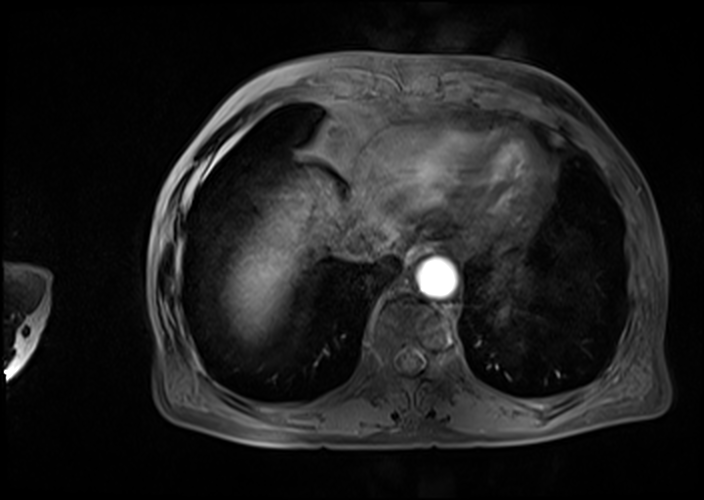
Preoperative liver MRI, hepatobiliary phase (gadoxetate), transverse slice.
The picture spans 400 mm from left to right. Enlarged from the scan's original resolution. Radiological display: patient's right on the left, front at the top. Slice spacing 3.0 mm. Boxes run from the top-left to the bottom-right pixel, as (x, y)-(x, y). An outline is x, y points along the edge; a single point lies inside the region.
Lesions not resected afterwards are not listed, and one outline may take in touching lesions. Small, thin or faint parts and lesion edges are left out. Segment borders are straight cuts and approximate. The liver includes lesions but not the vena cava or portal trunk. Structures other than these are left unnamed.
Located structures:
- Liver: outline (286, 206) (305, 212) (303, 235) (289, 256) (291, 267) (275, 307) (257, 329) (242, 333) (226, 313) (230, 282) (238, 262) (258, 239) (272, 214)
This slice passes through no resected lesion.